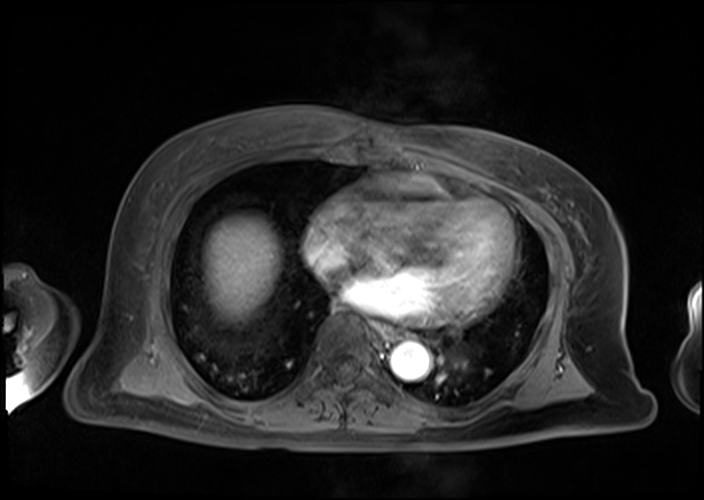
Liver MRI in the hepatobiliary phase after gadoxetic acid, transverse slice.
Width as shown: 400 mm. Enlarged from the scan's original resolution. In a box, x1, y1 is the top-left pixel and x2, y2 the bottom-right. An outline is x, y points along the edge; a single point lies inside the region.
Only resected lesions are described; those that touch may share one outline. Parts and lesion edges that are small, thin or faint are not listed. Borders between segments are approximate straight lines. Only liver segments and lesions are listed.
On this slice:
- Couinaud segment VII: outline 262,282 267,282 265,295 257,305 243,311 228,311 216,297 216,294 223,294 228,290
- Couinaud segment VIII: outline 232,222 243,222 267,234 273,246 273,261 267,281 216,293 212,287 214,240